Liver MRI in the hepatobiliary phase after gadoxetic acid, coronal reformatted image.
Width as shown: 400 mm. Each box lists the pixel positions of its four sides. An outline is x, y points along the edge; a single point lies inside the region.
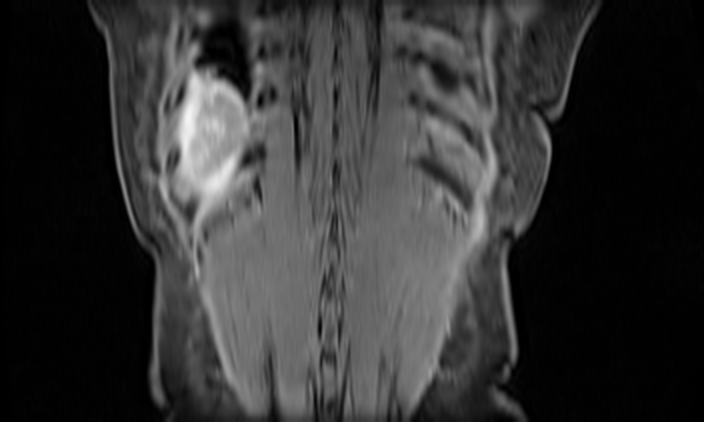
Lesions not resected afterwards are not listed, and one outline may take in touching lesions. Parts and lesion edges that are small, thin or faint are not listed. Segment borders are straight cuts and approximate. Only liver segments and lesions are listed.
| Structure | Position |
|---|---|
| segment VII | outline (196, 69) (217, 69) (215, 77) (233, 85) (249, 127) (225, 204) (212, 210) (197, 210) (194, 191) (177, 189) (182, 180) (174, 177) (182, 156) (174, 141) (180, 101) |